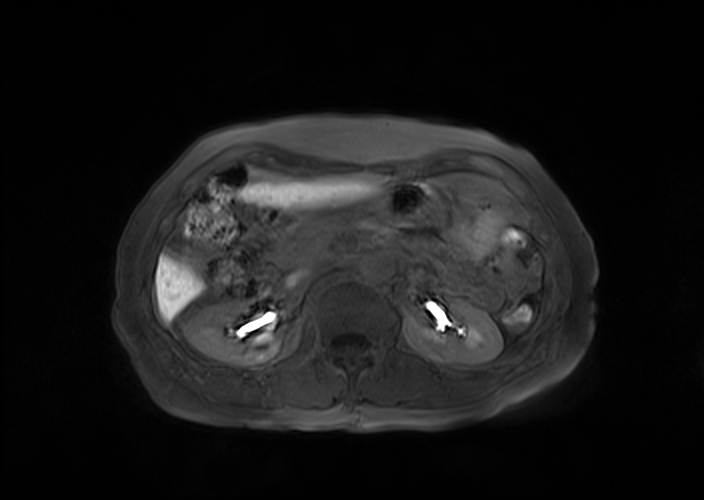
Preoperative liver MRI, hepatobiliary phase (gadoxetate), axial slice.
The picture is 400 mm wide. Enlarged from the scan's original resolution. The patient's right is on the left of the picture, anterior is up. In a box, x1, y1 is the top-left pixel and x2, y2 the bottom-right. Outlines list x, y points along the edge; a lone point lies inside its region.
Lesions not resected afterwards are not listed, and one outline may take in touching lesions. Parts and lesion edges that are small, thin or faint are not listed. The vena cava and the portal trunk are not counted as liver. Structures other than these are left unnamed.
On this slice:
- Liver: outline 160,260 167,260 180,270 189,272 201,286 191,299 169,317 162,311 158,297 156,274 and outline 256,184 365,184 369,189 363,193 319,203 274,205 246,201 242,197 242,190 246,186
- Right paraspinal muscle group (erector spinae): (285, 384)
- Left paraspinal muscle group (erector spinae): (404, 381)
No resected lesion lies on this slice.